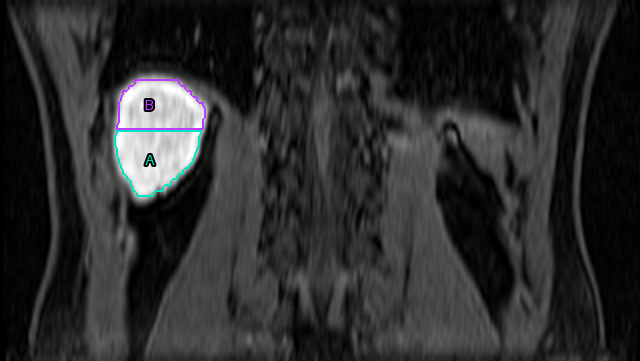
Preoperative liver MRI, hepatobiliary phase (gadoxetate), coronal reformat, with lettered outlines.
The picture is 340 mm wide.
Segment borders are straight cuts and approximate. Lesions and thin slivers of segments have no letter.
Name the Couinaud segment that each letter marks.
A: S6
B: S7